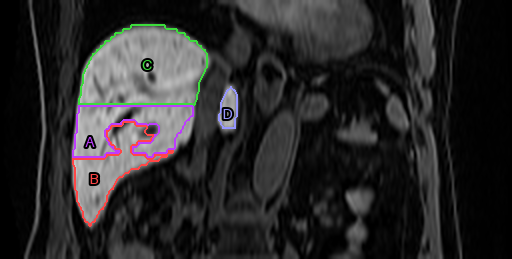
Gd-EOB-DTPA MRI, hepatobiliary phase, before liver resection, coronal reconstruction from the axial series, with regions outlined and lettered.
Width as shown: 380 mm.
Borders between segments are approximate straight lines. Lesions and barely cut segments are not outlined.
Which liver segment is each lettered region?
A: S5
B: S6
C: S8
D: S1